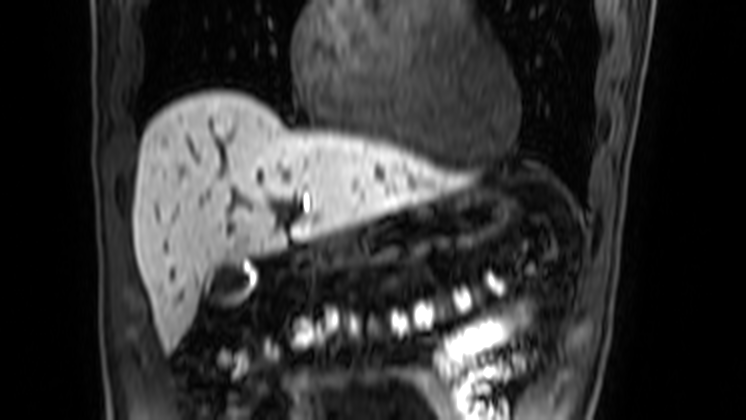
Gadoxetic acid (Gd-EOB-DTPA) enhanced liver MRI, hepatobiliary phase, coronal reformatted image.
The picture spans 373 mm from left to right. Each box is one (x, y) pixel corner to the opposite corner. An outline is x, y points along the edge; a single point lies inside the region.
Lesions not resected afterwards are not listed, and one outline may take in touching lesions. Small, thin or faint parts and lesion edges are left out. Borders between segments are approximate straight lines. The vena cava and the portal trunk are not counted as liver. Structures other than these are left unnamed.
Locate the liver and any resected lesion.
The liver is seen at outline 221,88 272,104 293,132 398,140 441,172 479,174 464,191 423,199 428,207 403,207 371,219 374,227 314,239 290,238 304,210 298,205 310,197 283,199 287,250 229,251 207,263 195,318 179,346 165,351 132,234 142,129 181,92.